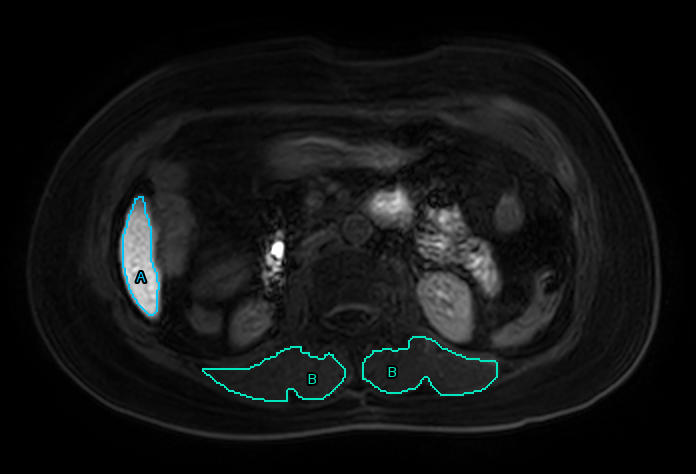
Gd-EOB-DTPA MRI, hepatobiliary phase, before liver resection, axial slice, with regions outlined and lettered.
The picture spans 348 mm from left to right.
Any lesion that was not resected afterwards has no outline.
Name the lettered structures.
A: liver
B: back muscle group (paraspinal)